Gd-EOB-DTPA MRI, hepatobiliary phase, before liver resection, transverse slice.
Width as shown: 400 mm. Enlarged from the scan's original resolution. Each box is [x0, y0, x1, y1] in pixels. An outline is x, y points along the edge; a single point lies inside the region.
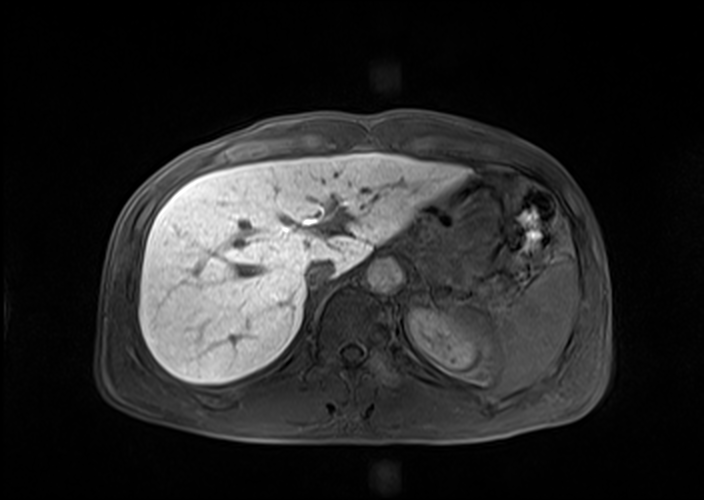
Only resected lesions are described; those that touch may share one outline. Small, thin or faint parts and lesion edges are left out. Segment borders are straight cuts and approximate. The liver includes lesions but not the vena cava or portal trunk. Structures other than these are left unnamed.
The liver lies at [138, 152, 473, 385]. The spleen is seen at [498, 264, 573, 383].
No resected lesion lies on this slice.